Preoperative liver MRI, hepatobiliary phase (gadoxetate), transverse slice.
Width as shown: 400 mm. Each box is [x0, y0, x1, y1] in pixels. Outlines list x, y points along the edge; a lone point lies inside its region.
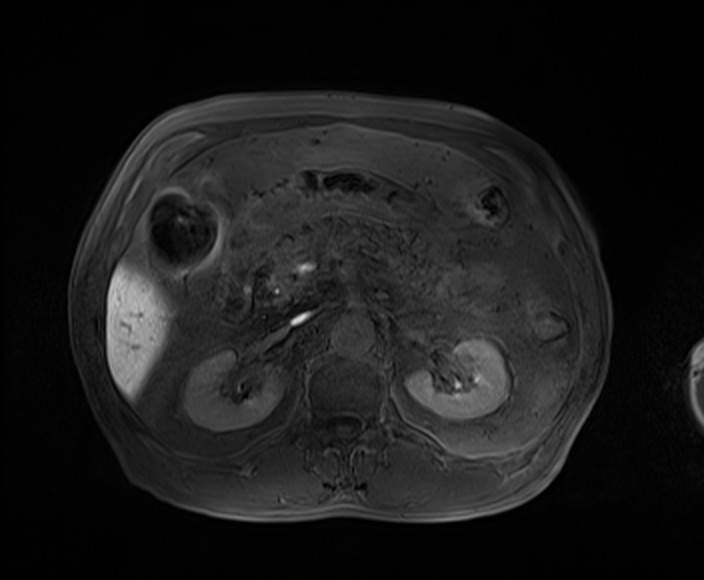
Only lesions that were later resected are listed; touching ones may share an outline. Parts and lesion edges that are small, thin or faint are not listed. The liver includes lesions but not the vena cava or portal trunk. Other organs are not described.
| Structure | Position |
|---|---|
| liver | outline 118,266 139,274 151,286 171,324 167,341 133,397 128,397 116,385 106,355 108,288 |
| right paraspinal muscle group | outline 284,450 303,452 303,469 312,474 320,460 335,456 337,477 325,486 329,493 300,505 291,499 275,503 228,501 210,497 196,487 198,476 249,478 264,460 |
| left paraspinal muscle group | outline 396,444 421,446 431,456 431,463 446,472 489,470 497,476 497,485 485,495 449,505 372,507 368,484 356,479 354,460 367,456 375,471 383,472 390,467 388,448 |
This slice passes through no resected lesion.